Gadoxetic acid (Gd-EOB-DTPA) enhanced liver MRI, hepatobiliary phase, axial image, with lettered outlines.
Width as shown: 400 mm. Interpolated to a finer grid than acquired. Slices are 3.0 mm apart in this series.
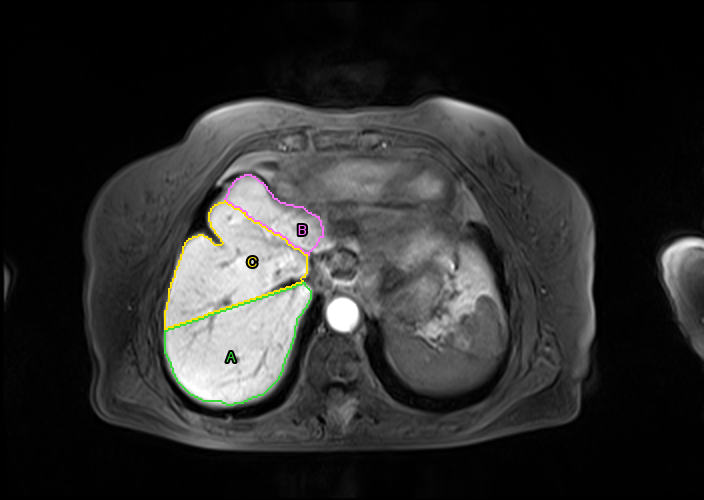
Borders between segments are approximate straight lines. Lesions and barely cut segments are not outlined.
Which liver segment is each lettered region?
A: segment VII
B: segment IV
C: segment VIII